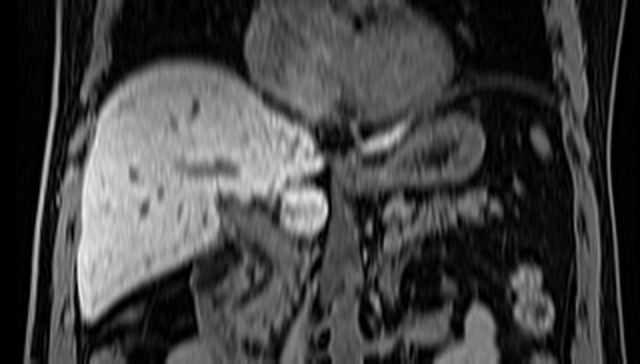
Gd-EOB-DTPA MRI, hepatobiliary phase, before liver resection, coronal reconstruction from the axial series.
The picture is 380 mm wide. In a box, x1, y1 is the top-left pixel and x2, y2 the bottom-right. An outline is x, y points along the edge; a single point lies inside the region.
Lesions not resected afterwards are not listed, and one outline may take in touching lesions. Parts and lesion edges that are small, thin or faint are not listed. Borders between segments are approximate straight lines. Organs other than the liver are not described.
Segment I: x1=268 y1=177 x2=327 y2=237. Segment II is seen at outline 298,131 306,131 307,135 311,137 313,150 321,158 321,165 319,170 313,171 310,176 305,178 305,181 301,181 298,176 295,176 290,181 292,170 290,163 298,140 and outline 393,126 405,127 405,130 401,132 401,135 397,137 396,141 392,141 390,146 382,146 380,151 366,150 366,142 370,142 372,137 378,137 381,131 391,131. Segment IV is seen at outline 230,76 246,86 267,111 274,111 290,126 297,127 287,181 275,186 267,196 240,196 234,175 238,122 232,114 228,94. Segment V occupies x1=78 y1=207 x2=219 y2=322. Segment VIII lies at x1=82 y1=61 x2=239 y2=206.
No lesion that was later resected is cut by this slice.